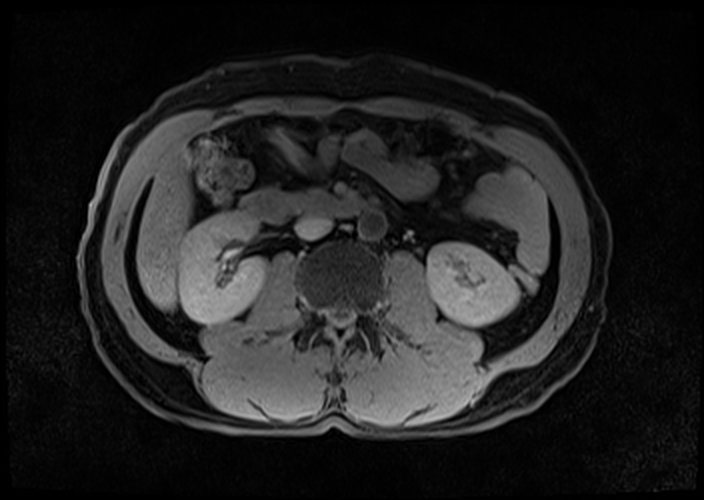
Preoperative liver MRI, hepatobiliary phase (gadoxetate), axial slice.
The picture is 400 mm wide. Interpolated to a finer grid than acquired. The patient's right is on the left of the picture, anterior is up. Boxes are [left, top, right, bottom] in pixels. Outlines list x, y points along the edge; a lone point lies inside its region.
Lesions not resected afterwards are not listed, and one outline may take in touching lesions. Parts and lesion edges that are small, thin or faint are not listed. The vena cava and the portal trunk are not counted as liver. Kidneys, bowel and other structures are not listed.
The liver is seen at [138, 156, 187, 311]. The right paraspinal musculature occupies [202, 336, 329, 415]. The left paraspinal musculature lies at [344, 340, 477, 421].
No resected lesion lies on this slice.